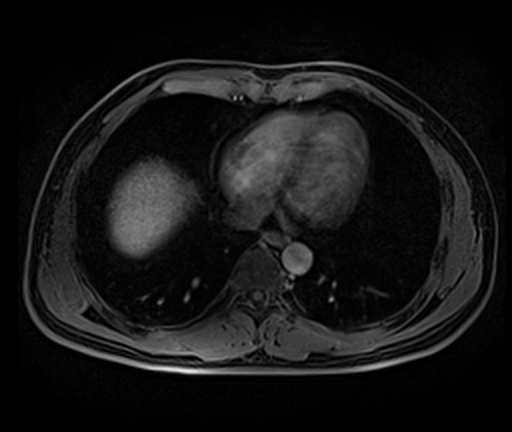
Preoperative liver MRI, hepatobiliary phase (gadoxetate), axial slice.
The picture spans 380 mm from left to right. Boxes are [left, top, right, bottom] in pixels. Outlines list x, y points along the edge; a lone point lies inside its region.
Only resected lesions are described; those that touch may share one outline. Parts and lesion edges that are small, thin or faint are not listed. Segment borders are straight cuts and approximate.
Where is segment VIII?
Outline 126,176 185,204 183,217 175,227 161,241 145,251 124,251 114,243 112,237 110,204 118,182.
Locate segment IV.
Outline 152,160 163,162 186,184 189,184 191,197 187,203 182,203 165,193 160,193 128,177 132,168.
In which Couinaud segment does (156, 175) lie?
Segment IV.
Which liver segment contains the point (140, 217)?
Segment VIII.
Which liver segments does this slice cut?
Segments IV and VIII.